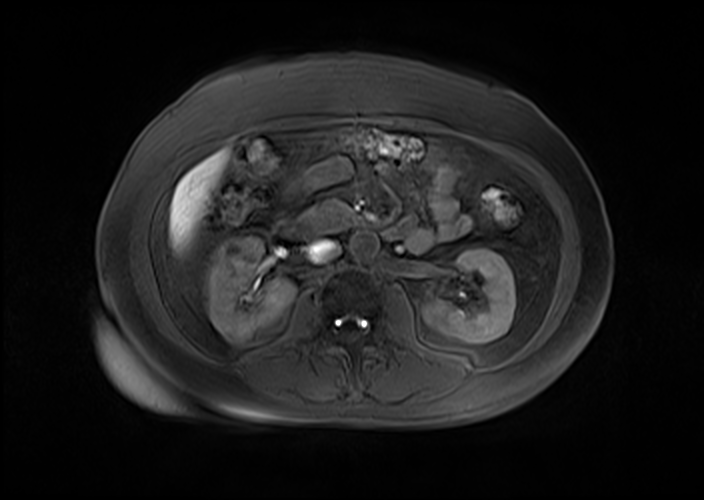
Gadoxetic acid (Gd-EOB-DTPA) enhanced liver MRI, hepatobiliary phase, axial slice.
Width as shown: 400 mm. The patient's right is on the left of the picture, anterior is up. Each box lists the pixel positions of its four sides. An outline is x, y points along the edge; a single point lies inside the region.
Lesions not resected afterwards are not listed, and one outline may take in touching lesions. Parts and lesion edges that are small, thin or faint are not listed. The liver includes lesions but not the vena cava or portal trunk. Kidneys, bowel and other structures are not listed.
{"liver": "outline (218, 152) (225, 152) (227, 161) (219, 177) (209, 188) (189, 235) (181, 243) (174, 243) (168, 231) (168, 208) (172, 192) (188, 170)", "right back muscle group (paraspinal)": "(289, 378)", "left back muscle group (paraspinal)": "(410, 375)"}
No resected lesion lies on this slice.